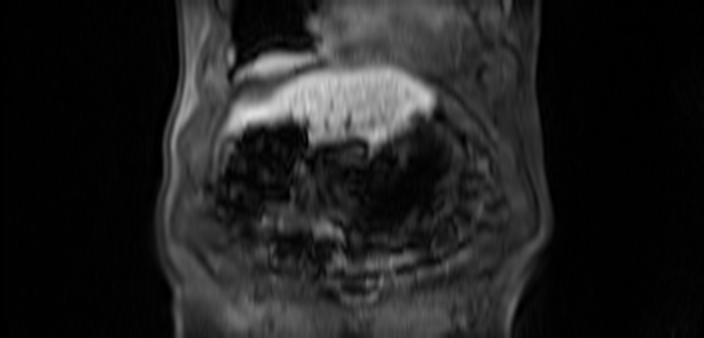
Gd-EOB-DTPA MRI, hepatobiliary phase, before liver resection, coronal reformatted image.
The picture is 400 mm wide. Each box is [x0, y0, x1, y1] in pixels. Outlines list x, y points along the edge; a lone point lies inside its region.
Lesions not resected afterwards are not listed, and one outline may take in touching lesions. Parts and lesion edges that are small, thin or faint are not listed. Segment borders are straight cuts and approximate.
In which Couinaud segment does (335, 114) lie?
Segment III (left lateral section, inferior).
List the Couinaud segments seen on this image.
Segments II, III and IV.
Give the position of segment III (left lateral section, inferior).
Outline 425,89 435,91 435,104 409,117 410,131 381,136 374,147 364,136 345,136 342,142 309,142 312,122 306,115 294,114 303,100 312,100 322,90.
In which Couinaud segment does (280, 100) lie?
Segment IV (left medial section).